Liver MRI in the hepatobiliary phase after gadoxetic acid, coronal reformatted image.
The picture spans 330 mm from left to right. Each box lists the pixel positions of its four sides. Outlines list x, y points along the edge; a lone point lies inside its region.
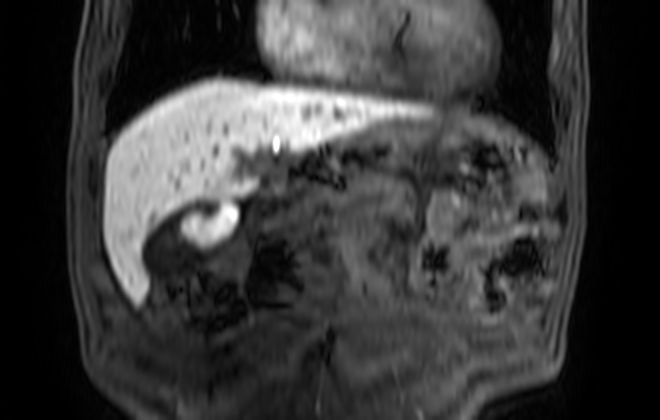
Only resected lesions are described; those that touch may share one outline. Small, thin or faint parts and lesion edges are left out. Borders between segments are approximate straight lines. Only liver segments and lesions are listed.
{"Couinaud segment II": "outline (256, 84) (259, 88) (330, 88) (333, 92) (366, 92) (387, 100) (414, 100) (417, 104) (428, 104) (431, 114) (426, 119) (387, 119) (312, 147) (262, 147) (254, 102)", "Couinaud segment IV": "outline (203, 80) (255, 84) (253, 102) (261, 147) (241, 161) (241, 170) (255, 182) (244, 195) (195, 199) (176, 207) (174, 185) (168, 174) (176, 126) (172, 109) (180, 92)", "Couinaud segment V": "outline (106, 180) (170, 180) (173, 185) (175, 207) (149, 229) (141, 245) (147, 290) (138, 303) (122, 286) (108, 254) (104, 238)", "Couinaud segment VIII": "outline (175, 92) (179, 94) (171, 109) (175, 126) (167, 169) (169, 179) (106, 179) (108, 157) (120, 133) (153, 104)"}
No resected lesion lies on this slice.